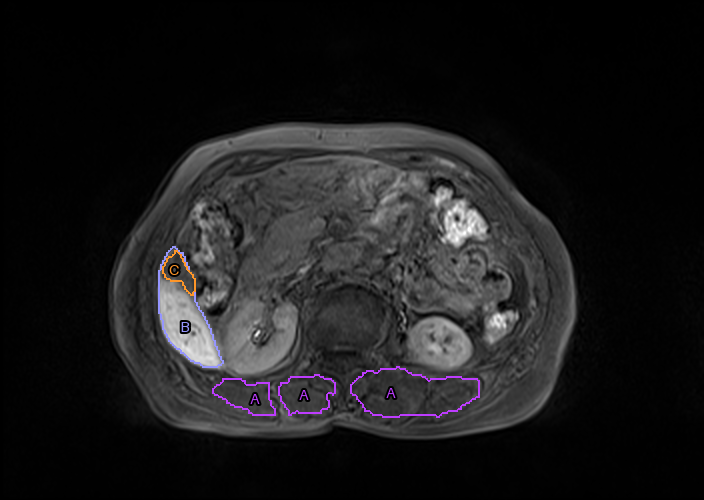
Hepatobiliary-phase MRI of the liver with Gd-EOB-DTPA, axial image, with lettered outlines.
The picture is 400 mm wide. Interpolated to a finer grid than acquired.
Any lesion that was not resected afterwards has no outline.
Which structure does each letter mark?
A: paraspinal muscle group
B: liver
C: liver lesion (later resected)